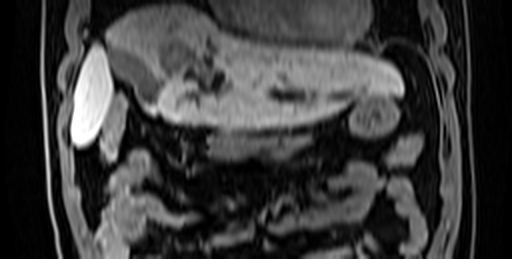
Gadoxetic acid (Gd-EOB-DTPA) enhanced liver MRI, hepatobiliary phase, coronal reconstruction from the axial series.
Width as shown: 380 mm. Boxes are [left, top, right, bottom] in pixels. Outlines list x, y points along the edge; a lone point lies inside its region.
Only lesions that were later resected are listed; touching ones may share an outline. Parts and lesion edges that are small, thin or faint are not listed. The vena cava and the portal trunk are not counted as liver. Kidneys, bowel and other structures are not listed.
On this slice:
- Liver: [70, 40, 115, 145] and [106, 4, 407, 128]
- Hepatic lesion: [158, 40, 195, 80]; measuring 32 mm on this slice; darker than the surrounding parenchyma